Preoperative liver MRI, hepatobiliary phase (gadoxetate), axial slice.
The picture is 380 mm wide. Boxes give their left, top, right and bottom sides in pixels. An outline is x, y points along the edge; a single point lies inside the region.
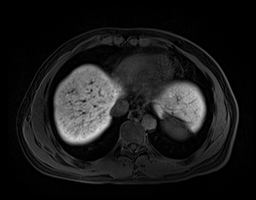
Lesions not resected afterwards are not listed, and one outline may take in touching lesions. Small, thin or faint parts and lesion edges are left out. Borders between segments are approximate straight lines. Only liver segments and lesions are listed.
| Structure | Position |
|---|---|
| segment II | (184, 100) |
| segment IV | (91, 77) |
| segment VII | (80, 131) |
| segment VIII | (72, 101) |
This slice passes through no resected lesion.